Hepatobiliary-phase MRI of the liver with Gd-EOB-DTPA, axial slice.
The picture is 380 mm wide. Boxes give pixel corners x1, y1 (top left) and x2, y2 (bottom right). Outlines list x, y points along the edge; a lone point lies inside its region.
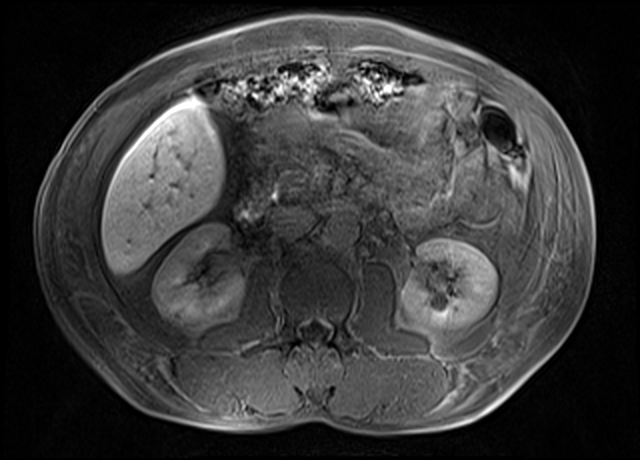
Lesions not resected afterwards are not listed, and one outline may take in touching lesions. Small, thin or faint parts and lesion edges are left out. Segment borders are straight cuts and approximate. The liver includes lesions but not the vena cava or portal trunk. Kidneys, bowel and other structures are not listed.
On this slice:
- Liver: outline 190,100 199,102 221,150 223,177 217,195 199,217 174,231 143,263 129,271 114,271 106,259 102,241 104,204 114,174 122,158 158,118
- Right back muscle group (paraspinal): outline 264,354 275,354 284,362 301,354 309,362 311,381 305,391 299,392 299,405 289,413 250,411 245,401 241,404 243,415 216,413 194,403 176,381 176,368 192,356 249,358
- Left back muscle group (paraspinal): outline 326,354 335,356 342,364 349,364 352,360 367,360 372,364 431,362 441,366 445,374 445,391 411,421 338,417 330,407 334,390 324,387 318,375 318,366
No lesion that was later resected is cut by this slice.